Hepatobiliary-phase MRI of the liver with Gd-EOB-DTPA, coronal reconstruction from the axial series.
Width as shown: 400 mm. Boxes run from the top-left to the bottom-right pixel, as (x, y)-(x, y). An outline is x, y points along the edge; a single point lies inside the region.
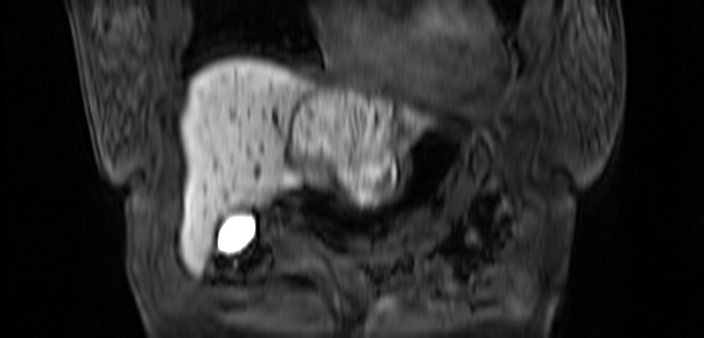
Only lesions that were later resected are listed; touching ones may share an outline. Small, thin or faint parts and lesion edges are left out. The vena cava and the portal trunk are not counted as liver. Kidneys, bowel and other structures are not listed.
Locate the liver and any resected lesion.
The liver is seen at outline (227, 58) (270, 58) (315, 85) (349, 85) (373, 100) (410, 106) (430, 116) (431, 125) (407, 143) (397, 188) (372, 210) (353, 205) (334, 173) (327, 175) (328, 189) (303, 173) (300, 189) (277, 189) (266, 205) (221, 210) (205, 267) (191, 279) (178, 252) (190, 172) (180, 122) (192, 75). The focal liver lesion occupies (290, 85)-(419, 210), longest diameter 80 mm here.